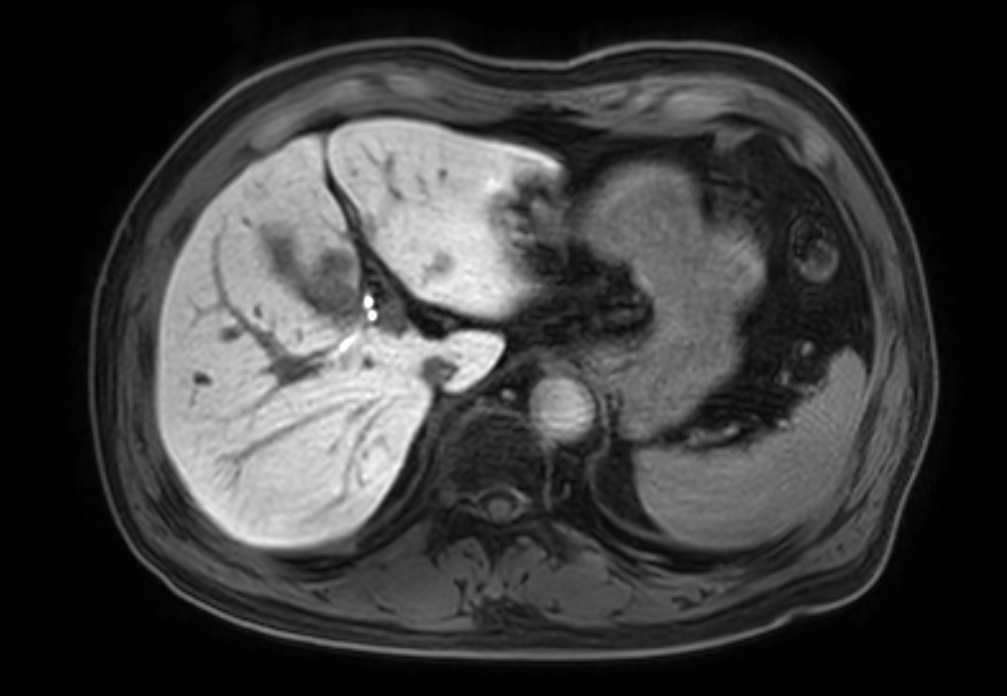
Gadoxetic acid (Gd-EOB-DTPA) enhanced liver MRI, hepatobiliary phase, transverse slice.
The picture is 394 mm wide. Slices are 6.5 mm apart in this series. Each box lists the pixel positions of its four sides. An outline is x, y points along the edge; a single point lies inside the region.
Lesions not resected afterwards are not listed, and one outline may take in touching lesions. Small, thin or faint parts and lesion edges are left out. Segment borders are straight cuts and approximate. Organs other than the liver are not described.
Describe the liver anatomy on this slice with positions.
Segment 1: (472, 353). Segment 3 lies at (435, 202). Segment 4 lies at (279, 219). Segment 7 lies at (296, 489). Segment 8 lies at (240, 360). Hepatic lesion: left=307, top=251, right=355, bottom=308, lying in segment 4, measuring 24 mm on this slice, hypointense to the surrounding liver.